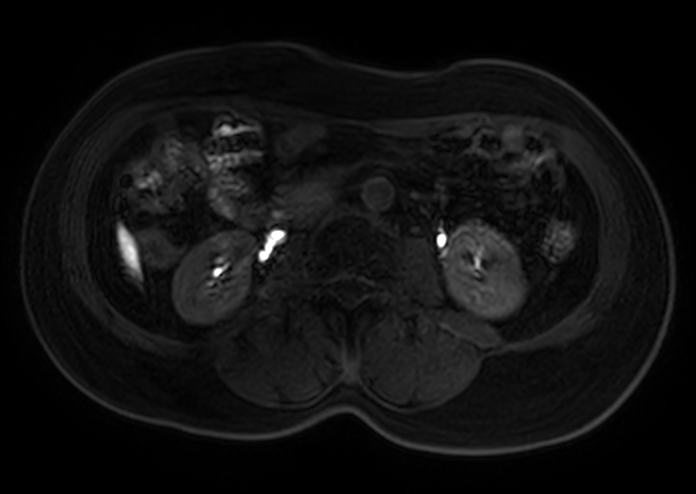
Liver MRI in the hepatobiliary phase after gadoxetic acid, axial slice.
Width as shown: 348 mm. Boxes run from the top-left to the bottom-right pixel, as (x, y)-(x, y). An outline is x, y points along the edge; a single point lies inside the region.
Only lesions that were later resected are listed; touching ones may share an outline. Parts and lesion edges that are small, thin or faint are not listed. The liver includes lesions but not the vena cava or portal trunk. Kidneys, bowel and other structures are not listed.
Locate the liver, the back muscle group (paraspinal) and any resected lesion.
The liver is seen at outline (118, 220) (121, 220) (121, 227) (125, 230) (125, 233) (129, 234) (131, 239) (135, 242) (135, 249) (137, 250) (137, 273) (139, 277) (136, 277) (130, 271) (130, 268) (126, 265) (126, 260) (120, 255) (122, 248) (118, 245) (118, 238) (116, 237). The right back muscle group (paraspinal) lies at outline (278, 310) (287, 310) (283, 314) (284, 324) (292, 312) (307, 310) (329, 326) (335, 348) (333, 373) (327, 385) (311, 399) (282, 399) (275, 405) (260, 405) (234, 391) (218, 373) (216, 362) (228, 344) (243, 338). The left back muscle group (paraspinal) occupies outline (386, 314) (397, 314) (400, 320) (427, 316) (444, 334) (471, 346) (477, 352) (477, 363) (465, 381) (435, 403) (396, 403) (380, 397) (364, 371) (364, 338) (370, 328) (386, 319).
This slice passes through no resected lesion.